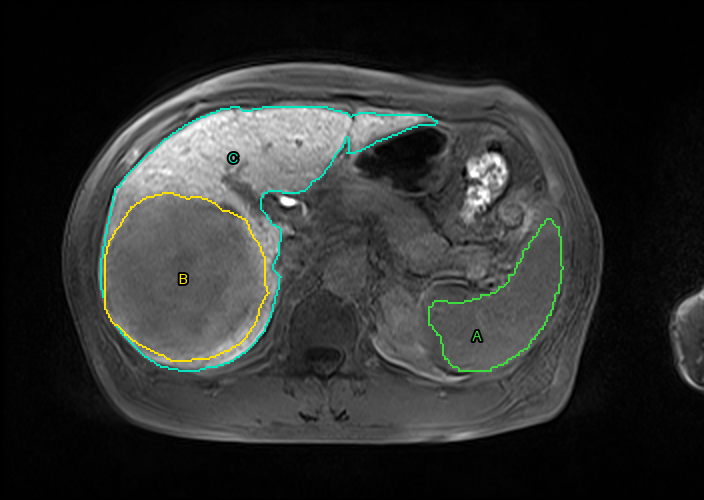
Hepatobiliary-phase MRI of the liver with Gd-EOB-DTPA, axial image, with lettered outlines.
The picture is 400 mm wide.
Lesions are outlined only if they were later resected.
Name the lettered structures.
A: spleen
B: lesion (later resected)
C: liver